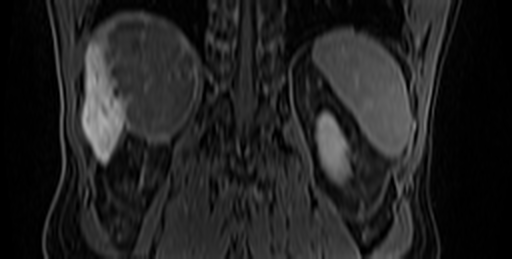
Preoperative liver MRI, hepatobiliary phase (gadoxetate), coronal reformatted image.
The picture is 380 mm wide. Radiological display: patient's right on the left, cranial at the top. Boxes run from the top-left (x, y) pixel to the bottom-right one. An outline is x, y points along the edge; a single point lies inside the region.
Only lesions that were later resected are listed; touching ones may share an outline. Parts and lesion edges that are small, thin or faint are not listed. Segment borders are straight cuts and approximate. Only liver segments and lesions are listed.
{"S6": "(80, 81) to (199, 161)", "S7": "(84, 12) to (201, 80)", "lesion": "(96, 12) to (201, 141); lying in S6 and S7; measuring 101 mm on this slice; hypointense relative to the liver"}